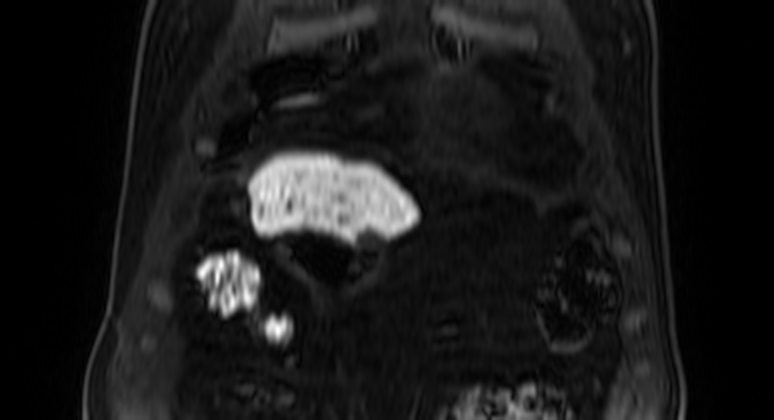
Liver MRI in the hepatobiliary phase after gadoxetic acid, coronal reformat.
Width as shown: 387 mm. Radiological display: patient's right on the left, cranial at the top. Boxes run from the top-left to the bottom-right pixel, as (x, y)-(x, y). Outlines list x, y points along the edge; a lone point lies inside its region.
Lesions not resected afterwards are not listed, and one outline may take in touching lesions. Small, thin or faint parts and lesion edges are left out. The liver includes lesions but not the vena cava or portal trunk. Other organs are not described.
Liver: outline (277, 152) (283, 156) (287, 152) (332, 152) (353, 168) (368, 168) (405, 196) (417, 197) (411, 201) (417, 218) (395, 231) (388, 243) (351, 243) (350, 235) (337, 235) (330, 227) (309, 227) (306, 223) (291, 223) (279, 229) (284, 235) (265, 239) (250, 222) (250, 197) (254, 194) (252, 185) (258, 165).